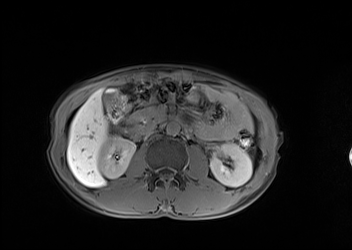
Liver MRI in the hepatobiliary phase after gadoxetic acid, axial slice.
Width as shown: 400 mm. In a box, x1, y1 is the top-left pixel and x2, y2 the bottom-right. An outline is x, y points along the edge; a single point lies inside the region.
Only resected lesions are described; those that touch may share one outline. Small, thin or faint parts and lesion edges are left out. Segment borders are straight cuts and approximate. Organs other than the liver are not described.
Segment 5: x1=68 y1=91 x2=106 y2=147. Segment 6 occupies x1=68 y1=146 x2=104 y2=186.